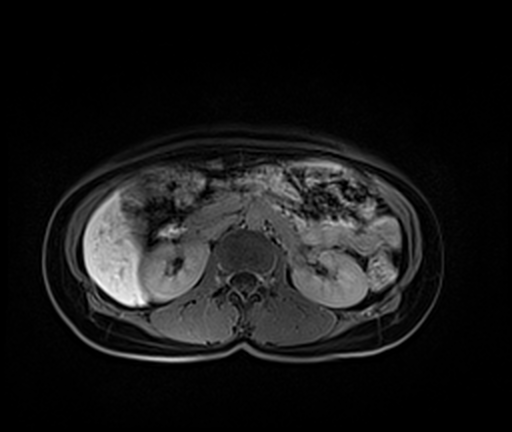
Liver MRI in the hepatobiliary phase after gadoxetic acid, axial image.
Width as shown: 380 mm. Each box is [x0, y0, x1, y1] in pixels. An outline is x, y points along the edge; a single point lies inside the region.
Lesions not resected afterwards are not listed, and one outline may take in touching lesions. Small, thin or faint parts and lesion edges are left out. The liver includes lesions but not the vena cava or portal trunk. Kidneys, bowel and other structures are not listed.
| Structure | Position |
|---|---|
| liver | outline 114,194 119,196 119,209 129,228 131,243 139,252 137,283 143,303 135,305 126,305 104,291 88,273 84,259 84,234 88,222 94,212 |
| right back muscle group (paraspinal) | outline 202,298 215,300 216,304 229,302 235,308 237,321 229,337 211,343 176,341 162,333 150,321 150,312 158,308 185,306 |
| left back muscle group (paraspinal) | outline 276,298 293,302 308,310 331,310 337,316 337,321 333,329 323,337 307,343 282,343 260,339 254,335 254,328 250,325 250,310 256,304 267,306 270,300 |